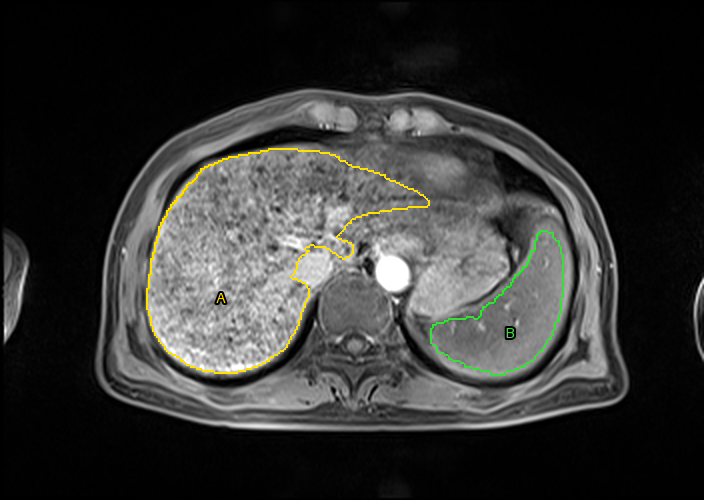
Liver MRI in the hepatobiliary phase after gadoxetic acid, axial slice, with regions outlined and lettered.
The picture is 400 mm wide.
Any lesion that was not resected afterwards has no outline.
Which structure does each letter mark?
A: liver
B: spleen